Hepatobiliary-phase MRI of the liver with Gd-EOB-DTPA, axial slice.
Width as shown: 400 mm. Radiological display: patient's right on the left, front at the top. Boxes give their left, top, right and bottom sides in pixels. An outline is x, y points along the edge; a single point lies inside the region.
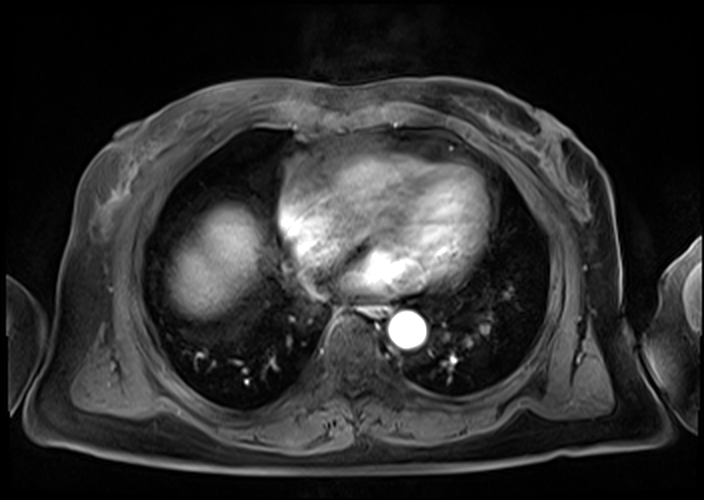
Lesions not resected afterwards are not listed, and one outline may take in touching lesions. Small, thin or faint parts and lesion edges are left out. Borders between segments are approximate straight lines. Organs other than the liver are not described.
Located structures:
- Segment IV: outline (216, 206) (239, 206) (247, 210) (259, 228) (263, 247) (259, 243) (252, 241) (241, 227) (234, 225) (227, 217) (224, 217) (224, 214)
- Segment VII: outline (228, 302) (243, 305) (240, 305) (233, 313) (230, 313) (225, 317) (220, 317) (219, 319) (200, 319) (199, 317) (194, 317) (193, 315) (184, 313) (184, 310) (197, 310) (198, 308) (227, 306)
- Segment VIII: outline (210, 208) (217, 208) (224, 218) (259, 244) (255, 279) (241, 303) (228, 301) (227, 305) (184, 309) (172, 291) (174, 272) (202, 214)
No resected lesion lies on this slice.